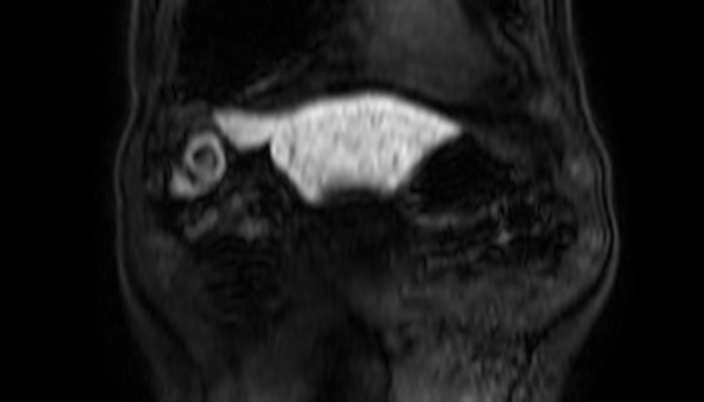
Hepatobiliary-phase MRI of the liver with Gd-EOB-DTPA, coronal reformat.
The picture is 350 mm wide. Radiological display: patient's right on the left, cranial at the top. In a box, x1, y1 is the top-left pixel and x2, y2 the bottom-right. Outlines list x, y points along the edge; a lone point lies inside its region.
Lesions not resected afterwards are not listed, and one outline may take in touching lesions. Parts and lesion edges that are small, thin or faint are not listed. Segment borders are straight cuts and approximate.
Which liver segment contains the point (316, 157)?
Segment 3.
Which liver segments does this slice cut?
Segments 2, 3 and 4.